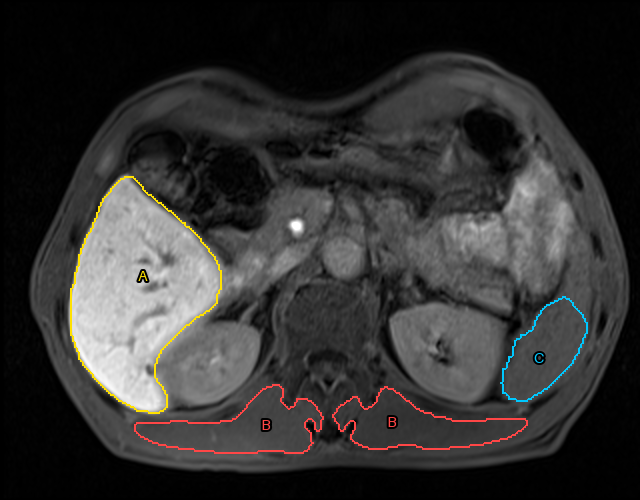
Liver MRI in the hepatobiliary phase after gadoxetic acid, axial image, with regions outlined and lettered.
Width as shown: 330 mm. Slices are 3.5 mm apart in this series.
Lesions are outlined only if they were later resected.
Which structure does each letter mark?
A: liver
B: paraspinal muscle group
C: spleen